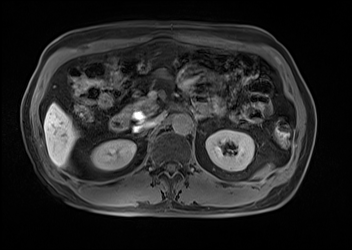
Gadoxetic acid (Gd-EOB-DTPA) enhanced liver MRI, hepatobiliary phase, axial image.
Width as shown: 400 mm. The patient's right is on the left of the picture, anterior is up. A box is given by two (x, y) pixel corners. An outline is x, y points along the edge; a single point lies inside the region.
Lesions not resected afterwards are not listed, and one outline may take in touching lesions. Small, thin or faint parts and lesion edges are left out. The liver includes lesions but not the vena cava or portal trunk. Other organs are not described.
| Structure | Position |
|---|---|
| liver | (44, 103)-(79, 167) |
| spleen | outline (267, 164) (269, 164) (270, 165) (270, 168) (262, 176) (256, 176) (255, 175) (255, 173) (256, 172) (260, 171) (262, 169) (262, 168) (264, 167) |
| right paraspinal musculature | (83, 176)-(168, 205) |
| left paraspinal musculature | (175, 176)-(259, 204) |
This slice passes through no resected lesion.